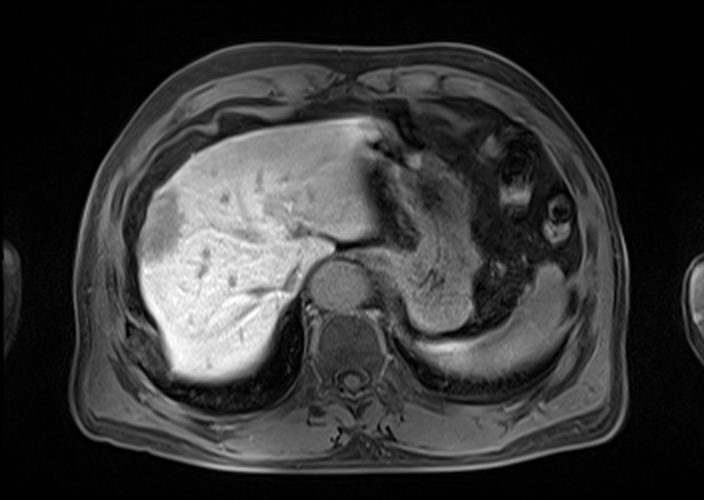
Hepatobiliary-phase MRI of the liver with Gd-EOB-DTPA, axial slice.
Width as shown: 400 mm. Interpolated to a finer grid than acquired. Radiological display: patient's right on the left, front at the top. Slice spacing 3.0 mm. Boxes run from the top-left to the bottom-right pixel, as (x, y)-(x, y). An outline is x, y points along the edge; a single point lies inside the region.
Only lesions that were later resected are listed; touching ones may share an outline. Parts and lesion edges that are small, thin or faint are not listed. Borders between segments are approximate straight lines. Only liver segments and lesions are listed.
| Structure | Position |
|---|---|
| segment I | outline (294, 234) (317, 234) (329, 238) (333, 251) (304, 271) (297, 265) (292, 265) (284, 251) (286, 240) |
| segment II | (292, 118)-(377, 239) |
| segment IV | outline (280, 126) (291, 126) (293, 132) (305, 224) (305, 233) (298, 229) (285, 240) (283, 247) (152, 203) (154, 192) (165, 186) (194, 154) (234, 136) |
| segment VII | (150, 290)-(285, 379) |
| segment VIII | outline (150, 204) (281, 246) (293, 267) (279, 289) (150, 309) (140, 285) (138, 255) (140, 228) (146, 223) |
| lesion | (138, 184)-(185, 263); in segment VIII, partly also segment IV; 47 mm across on this slice; darker than the surrounding parenchyma |